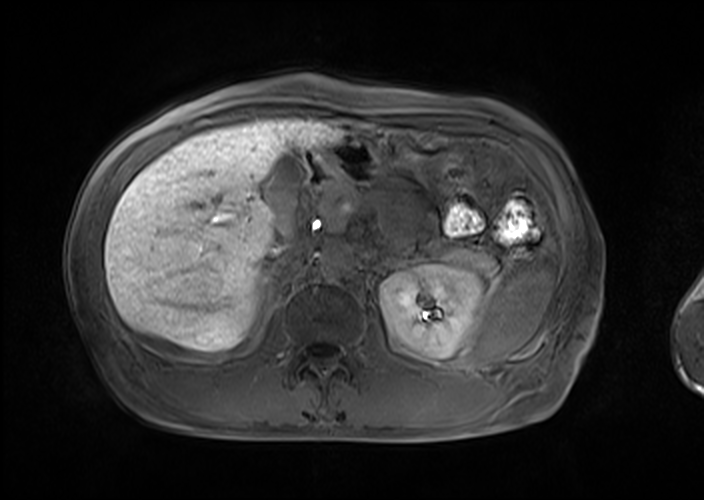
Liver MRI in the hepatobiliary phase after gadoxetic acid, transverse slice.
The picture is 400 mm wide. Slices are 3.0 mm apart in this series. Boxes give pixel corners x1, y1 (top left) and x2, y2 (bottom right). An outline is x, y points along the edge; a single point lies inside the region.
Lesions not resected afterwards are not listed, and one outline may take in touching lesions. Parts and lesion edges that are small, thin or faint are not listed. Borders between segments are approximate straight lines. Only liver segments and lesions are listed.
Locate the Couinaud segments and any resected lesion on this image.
Segment IV (left medial section) occupies outline 286,118 315,118 335,128 337,135 327,147 282,149 260,124. Segment V (right anterior section, inferior) is seen at outline 246,122 259,122 283,150 281,161 257,184 261,201 271,212 271,221 265,229 140,175 146,166 178,142 214,126. Segment VI (right posterior section, inferior): outline 136,176 260,230 267,228 261,256 263,295 251,324 253,331 229,351 192,351 148,337 128,325 114,309 102,267 104,244 114,210.
No resected lesion lies on this slice.